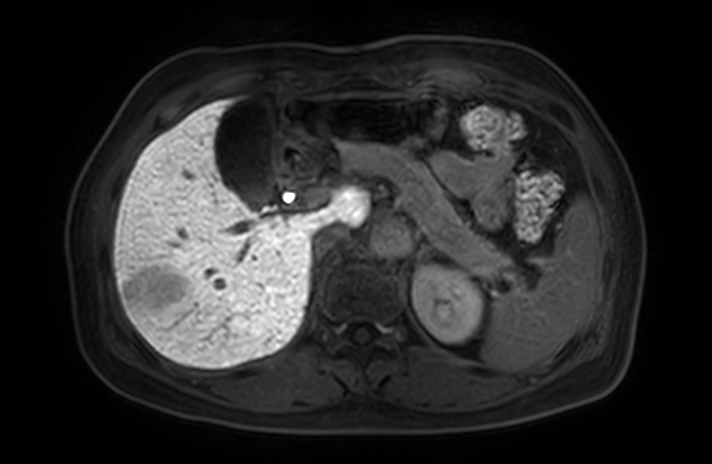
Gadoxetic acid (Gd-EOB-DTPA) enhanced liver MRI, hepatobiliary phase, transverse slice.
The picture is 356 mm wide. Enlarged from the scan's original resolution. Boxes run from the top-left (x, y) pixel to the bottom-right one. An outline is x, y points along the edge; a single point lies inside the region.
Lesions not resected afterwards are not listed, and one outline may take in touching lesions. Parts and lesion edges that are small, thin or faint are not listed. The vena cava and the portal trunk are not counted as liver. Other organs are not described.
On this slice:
- Liver: outline 216,102 225,105 213,136 215,165 223,185 250,212 260,218 313,216 332,201 336,192 355,188 367,196 367,213 357,225 332,221 316,225 311,232 303,313 293,335 279,349 225,367 198,367 160,353 130,319 120,293 114,238 120,202 140,154 190,114
- Spleen: outline 578,200 589,202 597,228 595,283 591,284 591,299 583,317 555,351 544,353 535,363 490,363 484,353 484,342 488,341 494,302 531,294 550,275 560,224 566,221 568,208
- Right paraspinal muscle group (erector spinae): (208, 350) to (357, 405)
- Left paraspinal muscle group (erector spinae): (372, 356) to (519, 401)
- Lesion: (122, 264) to (191, 311); longest diameter 35 mm here; hypointense relative to the liver